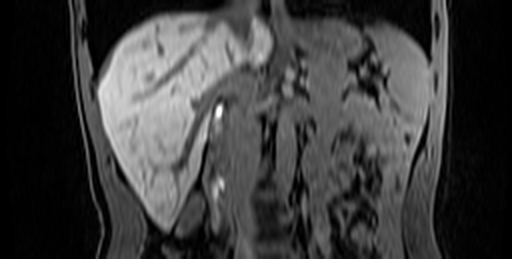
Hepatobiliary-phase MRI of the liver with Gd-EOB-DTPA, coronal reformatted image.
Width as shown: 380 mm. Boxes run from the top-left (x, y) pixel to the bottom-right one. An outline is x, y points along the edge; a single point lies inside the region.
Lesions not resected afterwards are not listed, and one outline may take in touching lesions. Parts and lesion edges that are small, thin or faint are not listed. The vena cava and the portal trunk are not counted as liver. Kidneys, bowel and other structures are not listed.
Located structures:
- Liver: outline 183,12 208,16 210,20 224,24 239,55 224,76 189,102 192,109 207,118 205,140 201,146 199,168 169,229 165,230 148,213 118,160 102,116 100,86 110,67 114,49 127,32 153,16 181,16 and outline 255,16 265,25 271,41 271,47 264,60 259,60 254,55 250,43 252,21
- Spleen: outline 369,24 394,24 419,45 429,61 427,91 431,95 423,124 412,124 412,118 398,108 396,94 384,83 390,79 392,65 378,55 372,37 366,35
No resected lesion lies on this slice.